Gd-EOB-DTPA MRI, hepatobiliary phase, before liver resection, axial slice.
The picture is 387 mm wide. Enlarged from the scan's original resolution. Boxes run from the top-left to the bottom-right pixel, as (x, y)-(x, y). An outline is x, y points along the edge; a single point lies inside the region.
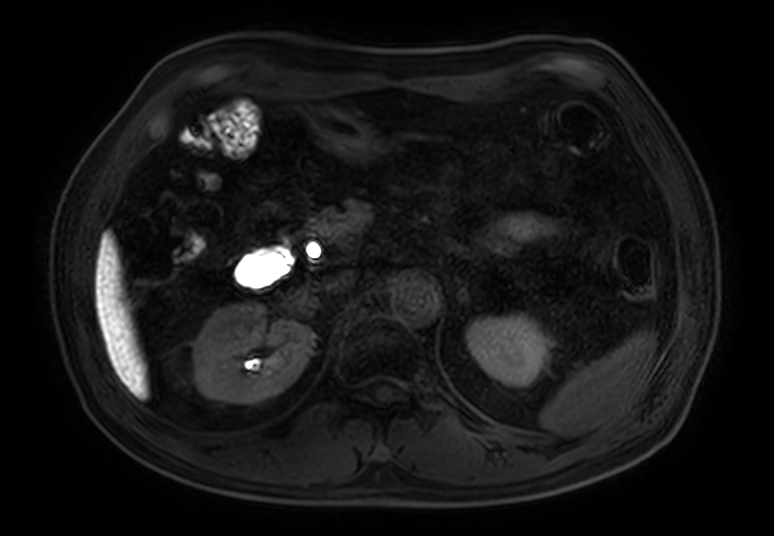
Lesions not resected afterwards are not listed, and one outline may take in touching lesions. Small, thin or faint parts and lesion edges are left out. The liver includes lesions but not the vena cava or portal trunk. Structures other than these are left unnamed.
The liver lies at outline (108, 234) (113, 236) (117, 248) (117, 303) (143, 382) (143, 389) (137, 395) (130, 393) (114, 373) (98, 319) (96, 268) (104, 236). The spleen lies at outline (644, 332) (655, 338) (655, 351) (639, 383) (631, 388) (629, 399) (617, 408) (617, 413) (602, 419) (593, 429) (548, 429) (542, 414) (558, 390) (578, 372) (599, 364) (602, 358). The right paraspinal muscle group (erector spinae) occupies (216, 402)-(373, 479). Left paraspinal muscle group (erector spinae): (390, 400)-(545, 481).
No lesion that was later resected is cut by this slice.